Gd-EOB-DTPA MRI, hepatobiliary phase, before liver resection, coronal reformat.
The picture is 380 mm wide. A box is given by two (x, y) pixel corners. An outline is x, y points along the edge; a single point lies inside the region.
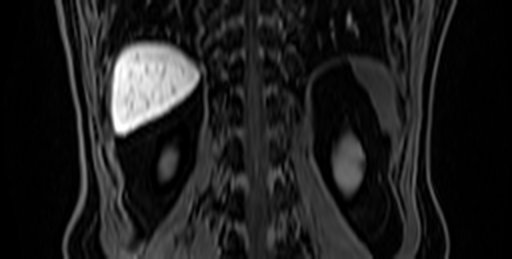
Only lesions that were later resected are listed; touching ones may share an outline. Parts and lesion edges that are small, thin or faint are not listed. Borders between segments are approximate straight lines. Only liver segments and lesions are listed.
{"segment VI": "outline (114, 81) (195, 81) (195, 83) (186, 96) (183, 96) (177, 104) (173, 104) (171, 108) (167, 108) (165, 112) (161, 112) (159, 116) (153, 116) (151, 120) (143, 120) (135, 128) (129, 128) (126, 133) (117, 133) (112, 120)", "segment VII": "outline (132, 45) (169, 45) (171, 49) (179, 49) (185, 59) (197, 69) (197, 79) (114, 80) (118, 57) (124, 49) (130, 49)"}
No lesion that was later resected is cut by this slice.